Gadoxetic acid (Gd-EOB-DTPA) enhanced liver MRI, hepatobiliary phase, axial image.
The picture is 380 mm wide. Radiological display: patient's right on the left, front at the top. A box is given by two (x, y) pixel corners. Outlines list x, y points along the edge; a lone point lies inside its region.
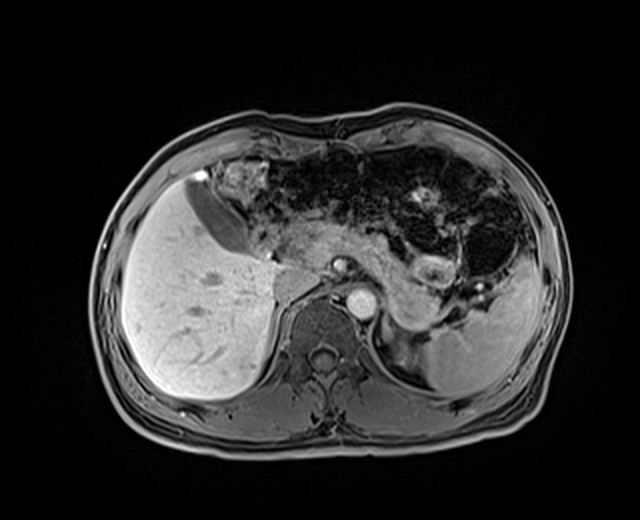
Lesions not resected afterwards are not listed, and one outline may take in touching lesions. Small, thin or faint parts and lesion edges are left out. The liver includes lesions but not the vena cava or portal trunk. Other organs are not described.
Liver: outline (180, 180) (185, 182) (185, 195) (199, 223) (220, 246) (267, 260) (275, 266) (271, 280) (273, 309) (269, 316) (269, 333) (257, 373) (249, 385) (231, 397) (178, 399) (164, 395) (136, 361) (122, 323) (122, 280) (138, 226) (156, 200). Spleen: outline (522, 258) (535, 266) (537, 309) (509, 361) (475, 391) (448, 393) (430, 383) (424, 375) (424, 350) (442, 334) (463, 330) (489, 312) (512, 281) (514, 266).
No resected lesion lies on this slice.